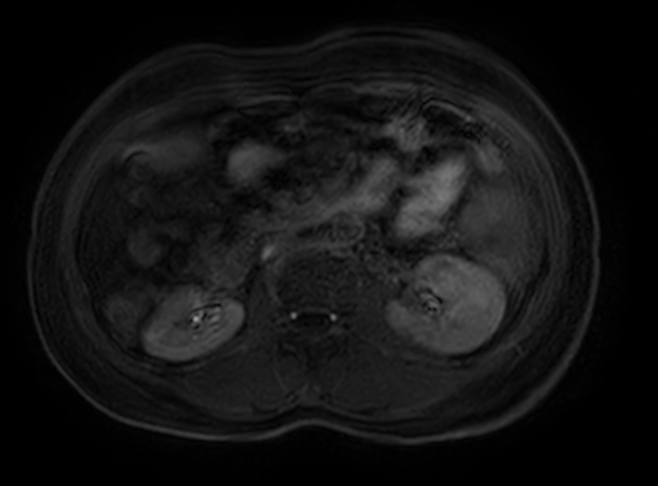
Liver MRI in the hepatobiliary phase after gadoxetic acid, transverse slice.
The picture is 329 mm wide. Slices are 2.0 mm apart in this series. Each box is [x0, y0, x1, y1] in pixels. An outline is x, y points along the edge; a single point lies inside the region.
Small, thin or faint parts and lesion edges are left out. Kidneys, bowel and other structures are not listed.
The spleen is seen at outline 482,190 509,194 523,218 531,244 531,275 523,281 504,277 493,261 476,251 470,239 466,208 472,196.